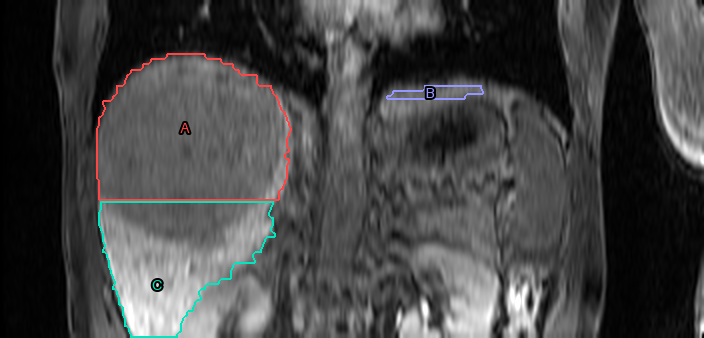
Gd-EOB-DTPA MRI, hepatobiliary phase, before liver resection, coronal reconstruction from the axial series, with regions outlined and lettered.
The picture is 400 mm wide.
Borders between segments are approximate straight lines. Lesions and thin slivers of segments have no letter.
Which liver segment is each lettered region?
A: Couinaud segment VII
B: Couinaud segment II
C: Couinaud segment VI